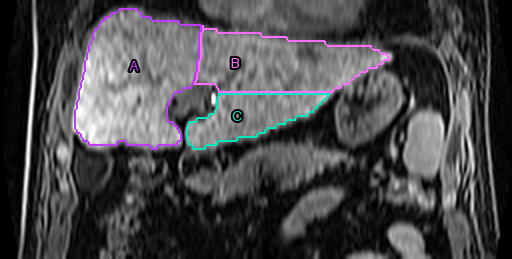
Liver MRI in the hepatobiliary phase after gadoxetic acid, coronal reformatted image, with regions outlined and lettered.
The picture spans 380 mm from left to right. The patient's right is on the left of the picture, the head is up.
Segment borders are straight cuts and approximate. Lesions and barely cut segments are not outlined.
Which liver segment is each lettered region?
A: segment IV (left medial section)
B: segment II (left lateral section, superior)
C: segment III (left lateral section, inferior)